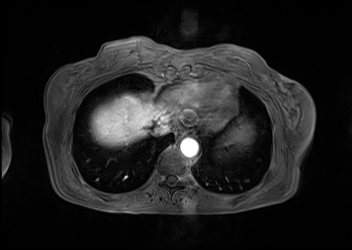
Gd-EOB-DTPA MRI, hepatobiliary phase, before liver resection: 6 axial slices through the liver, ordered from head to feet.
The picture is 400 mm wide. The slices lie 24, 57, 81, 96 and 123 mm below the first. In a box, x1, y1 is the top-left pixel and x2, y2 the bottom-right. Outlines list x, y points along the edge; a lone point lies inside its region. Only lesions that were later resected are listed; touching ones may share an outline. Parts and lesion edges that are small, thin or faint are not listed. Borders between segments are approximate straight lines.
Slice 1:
Shows segments II, IV, VII and VIII.
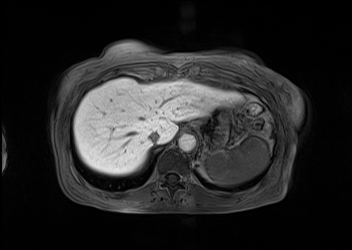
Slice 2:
Shows segments I, II, IV, VII and VIII.
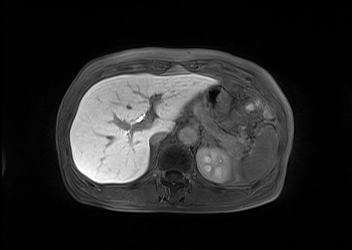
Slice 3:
Shows segments I, III, IV, VII and VIII.
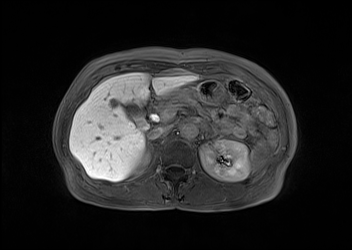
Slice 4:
Shows segments III, IV, V and VI. Lesion at x1=108 y1=97 x2=119 y2=108, located in segment V, longest diameter 14 mm here, hypointense to the surrounding liver.
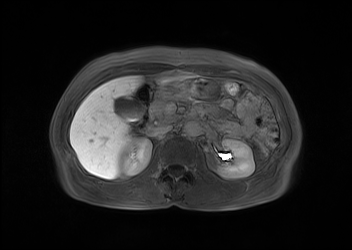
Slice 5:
Shows segments IV, V and VI.
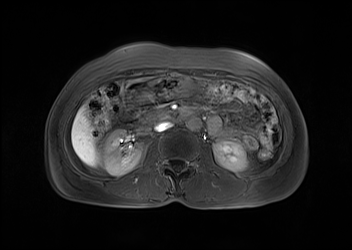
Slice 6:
Shows the liver.
Overall: lesion in segment V, up to 14 mm across; later resected. Histology of the resected specimen: hepatic metastasis.